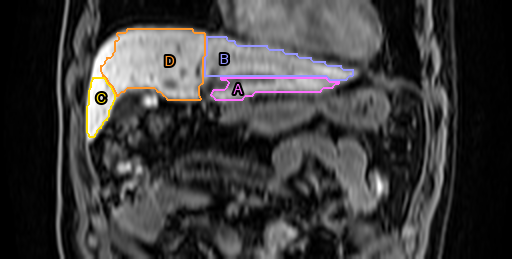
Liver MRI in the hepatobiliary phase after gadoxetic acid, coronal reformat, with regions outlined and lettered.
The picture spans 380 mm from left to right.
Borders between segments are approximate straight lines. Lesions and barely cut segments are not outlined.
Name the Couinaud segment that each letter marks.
A: segment 3
B: segment 2
C: segment 5
D: segment 4